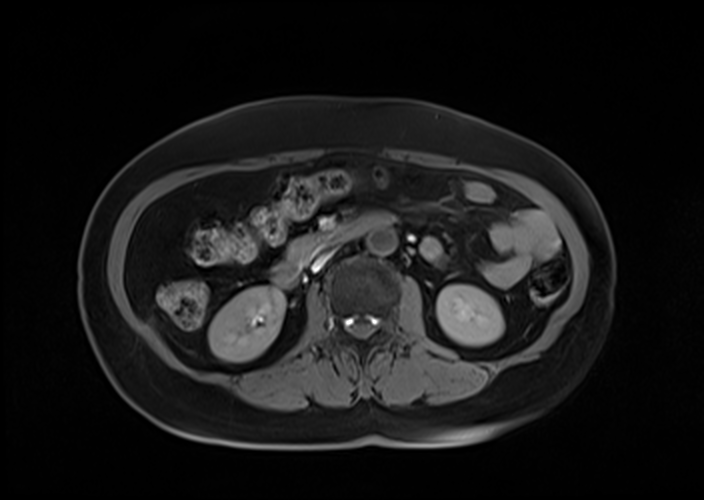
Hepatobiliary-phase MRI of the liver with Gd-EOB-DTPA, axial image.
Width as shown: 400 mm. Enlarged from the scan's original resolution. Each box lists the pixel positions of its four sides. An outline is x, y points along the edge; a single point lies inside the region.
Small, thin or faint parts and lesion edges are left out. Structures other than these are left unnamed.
Anatomy and findings:
- Right back muscle group (paraspinal): left=246, top=346, right=355, bottom=409
- Left back muscle group (paraspinal): left=372, top=350, right=481, bottom=405